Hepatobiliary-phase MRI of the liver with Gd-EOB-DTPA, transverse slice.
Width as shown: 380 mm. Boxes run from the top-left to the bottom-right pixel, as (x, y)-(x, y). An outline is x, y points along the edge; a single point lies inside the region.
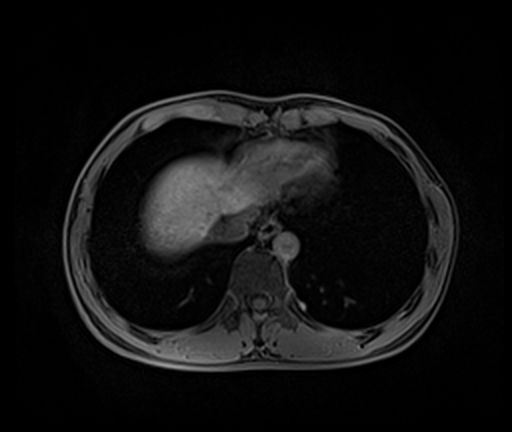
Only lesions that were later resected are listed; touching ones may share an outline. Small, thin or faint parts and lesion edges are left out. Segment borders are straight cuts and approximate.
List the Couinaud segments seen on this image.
Segments 2, 4, 7 and 8.
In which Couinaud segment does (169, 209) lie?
Segment 8.
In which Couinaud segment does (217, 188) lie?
Segment 4.